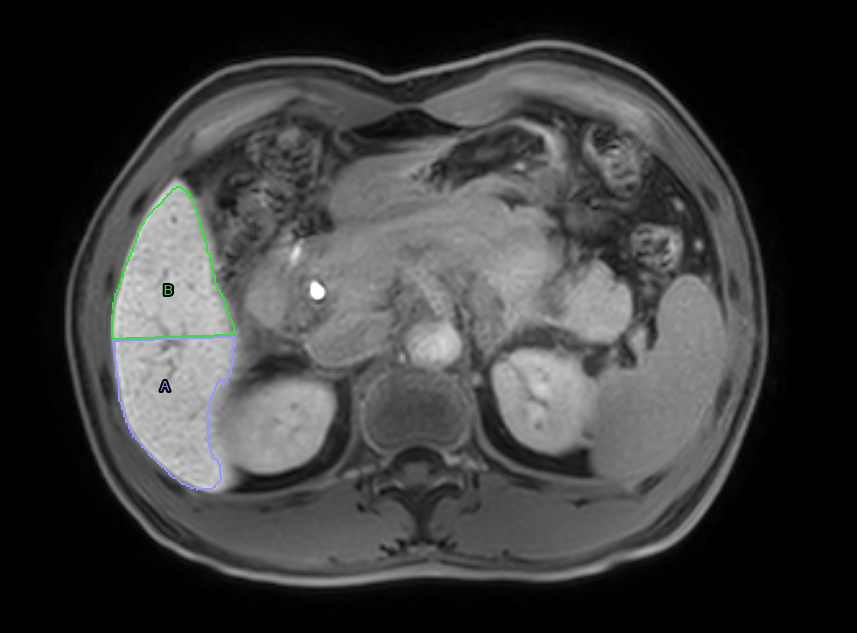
Preoperative liver MRI, hepatobiliary phase (gadoxetate), transverse slice, with lettered outlines.
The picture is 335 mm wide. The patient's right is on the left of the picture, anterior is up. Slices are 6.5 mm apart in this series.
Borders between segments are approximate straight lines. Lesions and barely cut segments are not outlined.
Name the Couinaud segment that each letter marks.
A: S6
B: S5